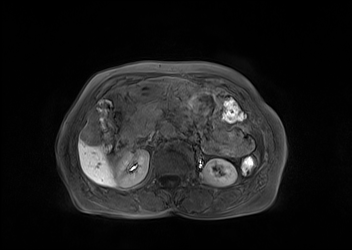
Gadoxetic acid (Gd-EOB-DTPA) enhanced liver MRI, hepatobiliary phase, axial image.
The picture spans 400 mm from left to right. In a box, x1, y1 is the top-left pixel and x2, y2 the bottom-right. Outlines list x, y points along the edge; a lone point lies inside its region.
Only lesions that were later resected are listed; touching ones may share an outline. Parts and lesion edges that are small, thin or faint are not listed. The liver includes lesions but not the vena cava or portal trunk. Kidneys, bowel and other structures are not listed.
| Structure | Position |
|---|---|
| liver | outline 89,122 97,123 100,127 103,148 107,161 111,166 116,184 114,187 95,182 83,171 78,150 78,139 79,134 |
| right paraspinal musculature | (148, 199) |
| left paraspinal musculature | outline 194,185 199,185 211,190 223,188 239,189 240,196 237,197 229,205 221,208 209,208 195,211 184,210 181,201 176,198 176,194 184,187 |
| hepatic lesion | outline 87,125 95,125 99,129 100,138 101,139 101,142 99,145 90,146 86,144 84,141 81,139 80,134 82,130; 27 mm across on this slice; darker than the surrounding parenchyma |